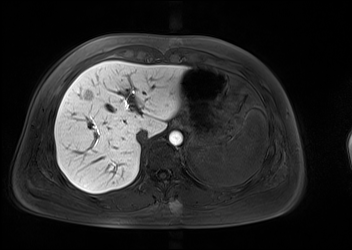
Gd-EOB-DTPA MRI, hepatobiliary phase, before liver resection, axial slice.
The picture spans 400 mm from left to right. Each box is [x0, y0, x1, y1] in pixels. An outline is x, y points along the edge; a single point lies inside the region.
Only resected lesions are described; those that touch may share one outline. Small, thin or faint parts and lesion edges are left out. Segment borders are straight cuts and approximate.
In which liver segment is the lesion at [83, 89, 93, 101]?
Segment VIII.
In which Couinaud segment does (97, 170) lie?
Segment VII.
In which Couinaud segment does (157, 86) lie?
Segment II.
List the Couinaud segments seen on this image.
Segments I, II, IV, VII and VIII.
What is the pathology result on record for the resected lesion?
Regenerative nodules.